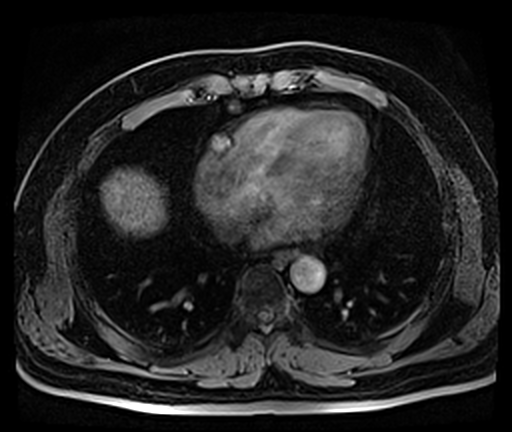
Hepatobiliary-phase MRI of the liver with Gd-EOB-DTPA, axial image.
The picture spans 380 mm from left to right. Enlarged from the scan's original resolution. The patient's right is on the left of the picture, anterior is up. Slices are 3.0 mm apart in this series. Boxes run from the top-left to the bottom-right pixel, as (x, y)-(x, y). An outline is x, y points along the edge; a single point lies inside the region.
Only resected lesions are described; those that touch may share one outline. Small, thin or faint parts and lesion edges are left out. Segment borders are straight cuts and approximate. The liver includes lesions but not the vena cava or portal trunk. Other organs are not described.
The liver occupies (102, 170)-(165, 235).
This slice passes through no resected lesion.